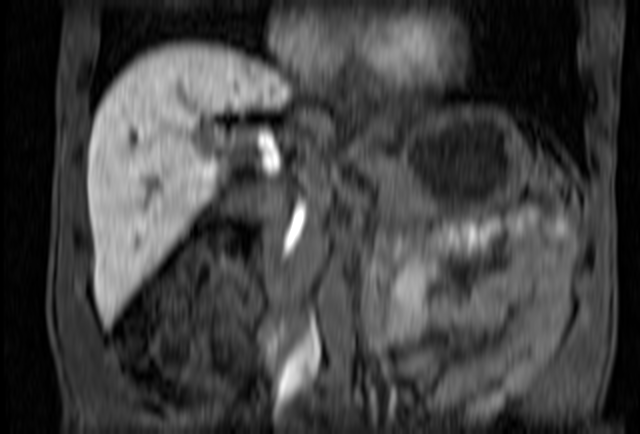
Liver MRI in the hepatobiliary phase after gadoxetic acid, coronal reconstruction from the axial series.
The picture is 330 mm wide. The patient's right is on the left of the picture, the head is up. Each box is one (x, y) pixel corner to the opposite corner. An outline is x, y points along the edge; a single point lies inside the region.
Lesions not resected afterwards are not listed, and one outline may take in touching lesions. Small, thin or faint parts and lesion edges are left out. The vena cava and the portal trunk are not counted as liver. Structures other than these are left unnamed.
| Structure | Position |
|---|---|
| liver | outline 167,41 216,41 219,47 236,47 263,68 276,68 293,93 284,107 245,107 242,114 221,116 227,140 237,147 219,150 215,177 219,188 177,232 177,242 165,252 159,269 143,279 140,291 107,331 92,303 94,245 86,195 90,130 98,103 118,69 |
No resected lesion lies on this slice.